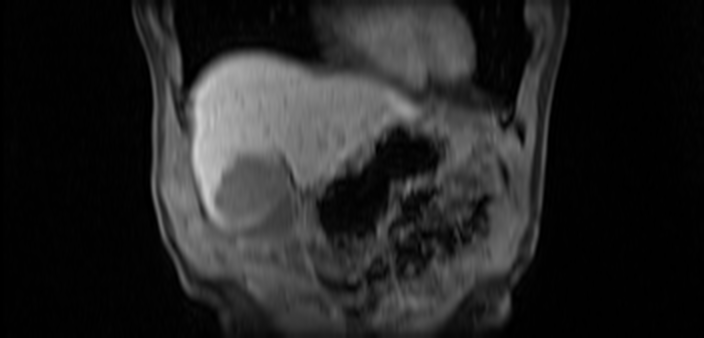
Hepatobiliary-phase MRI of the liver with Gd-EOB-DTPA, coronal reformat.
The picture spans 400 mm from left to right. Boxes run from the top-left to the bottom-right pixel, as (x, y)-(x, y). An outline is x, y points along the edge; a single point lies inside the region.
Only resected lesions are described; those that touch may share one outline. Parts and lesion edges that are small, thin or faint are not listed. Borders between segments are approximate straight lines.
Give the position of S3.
Outline (306, 111) (399, 111) (399, 114) (388, 126) (381, 128) (381, 135) (374, 142) (368, 142) (366, 147) (345, 159) (346, 168) (335, 168) (326, 179) (314, 179) (312, 184) (301, 184) (286, 162) (284, 143) (294, 122).
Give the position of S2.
Outline (333, 74) (358, 74) (361, 79) (372, 79) (375, 85) (387, 85) (387, 88) (403, 101) (405, 109) (306, 110) (320, 80) (330, 79).
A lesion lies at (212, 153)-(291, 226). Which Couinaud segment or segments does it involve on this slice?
S4.
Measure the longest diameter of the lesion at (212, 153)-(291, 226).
About 50 mm.
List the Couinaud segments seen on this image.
S2, S3 and S4.
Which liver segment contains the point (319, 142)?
S3.
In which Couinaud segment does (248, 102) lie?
S4.
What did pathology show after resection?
Hepatocellular carcinoma.